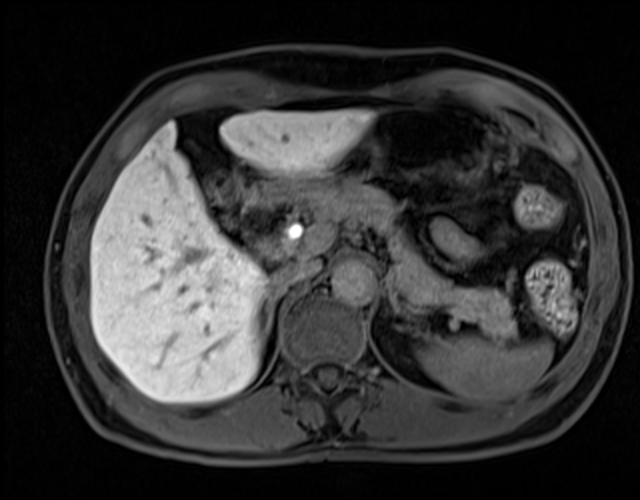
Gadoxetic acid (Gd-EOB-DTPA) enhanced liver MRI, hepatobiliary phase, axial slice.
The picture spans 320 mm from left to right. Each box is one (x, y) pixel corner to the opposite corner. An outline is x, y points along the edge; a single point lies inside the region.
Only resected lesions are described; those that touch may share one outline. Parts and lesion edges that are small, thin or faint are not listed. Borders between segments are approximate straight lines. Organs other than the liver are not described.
Segment III (left lateral section, inferior): (290, 142). Segment V (right anterior section, inferior) is seen at (156, 225). Segment VI (right posterior section, inferior) lies at (179, 341).